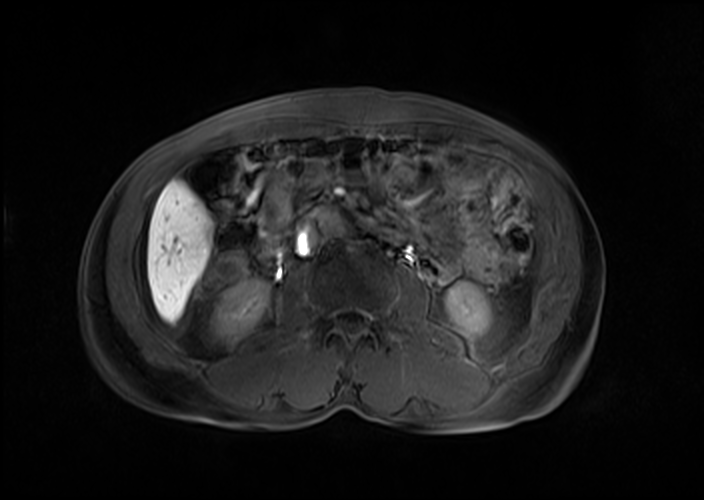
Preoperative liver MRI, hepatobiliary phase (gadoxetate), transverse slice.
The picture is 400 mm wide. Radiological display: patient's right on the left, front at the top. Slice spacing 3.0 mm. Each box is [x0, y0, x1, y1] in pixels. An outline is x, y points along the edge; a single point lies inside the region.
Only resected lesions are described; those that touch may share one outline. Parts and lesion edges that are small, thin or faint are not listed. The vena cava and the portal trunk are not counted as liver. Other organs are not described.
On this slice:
- Liver: [148, 178, 211, 323]
- Right paraspinal muscle group (erector spinae): [210, 340, 341, 407]
- Left paraspinal muscle group (erector spinae): [348, 342, 483, 411]
No lesion that was later resected is cut by this slice.